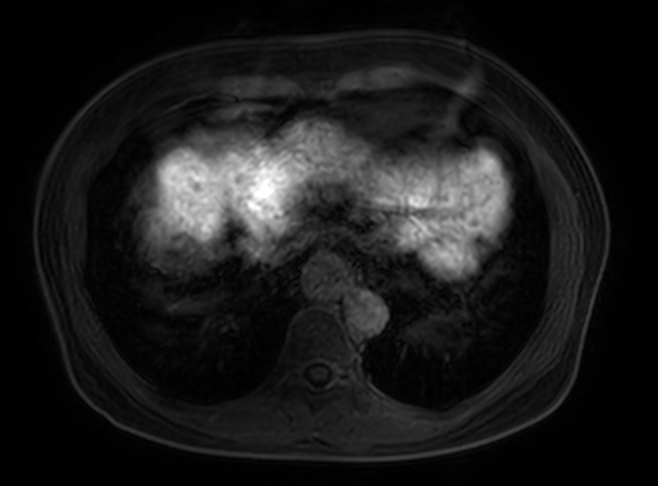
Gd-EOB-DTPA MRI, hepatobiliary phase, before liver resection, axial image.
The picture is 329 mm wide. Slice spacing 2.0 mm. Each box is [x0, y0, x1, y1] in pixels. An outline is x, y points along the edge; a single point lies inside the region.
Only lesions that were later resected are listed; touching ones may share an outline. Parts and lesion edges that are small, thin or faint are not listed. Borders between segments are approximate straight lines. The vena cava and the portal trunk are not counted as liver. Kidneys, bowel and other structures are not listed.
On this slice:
- Liver: [136, 120, 513, 281]
This slice passes through no resected lesion.